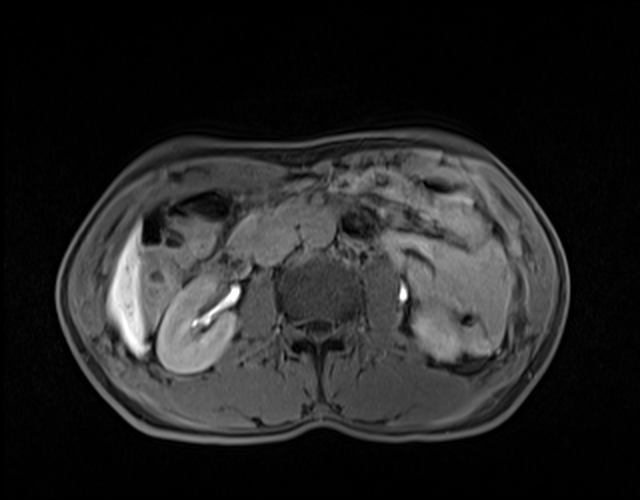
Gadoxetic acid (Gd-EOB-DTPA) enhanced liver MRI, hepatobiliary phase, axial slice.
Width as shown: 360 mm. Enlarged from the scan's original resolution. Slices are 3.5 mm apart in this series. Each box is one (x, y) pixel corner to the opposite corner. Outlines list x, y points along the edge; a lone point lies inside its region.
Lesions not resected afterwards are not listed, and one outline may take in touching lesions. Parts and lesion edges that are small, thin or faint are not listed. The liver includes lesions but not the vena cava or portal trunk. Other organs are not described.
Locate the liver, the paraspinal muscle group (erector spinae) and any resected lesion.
The liver occupies outline 140,224 139,271 143,282 141,311 145,318 145,339 149,349 145,355 138,357 124,343 120,332 108,319 106,298 124,242. The right paraspinal muscle group (erector spinae) is seen at outline 256,360 276,364 305,362 311,368 315,395 309,405 303,406 297,419 277,423 264,423 261,419 250,419 247,423 200,423 174,411 166,399 166,392 180,380 219,378. The left paraspinal muscle group (erector spinae) occupies outline 366,356 376,360 395,356 438,374 465,380 471,388 467,407 435,421 346,415 342,406 328,397 328,374 340,360 363,360.